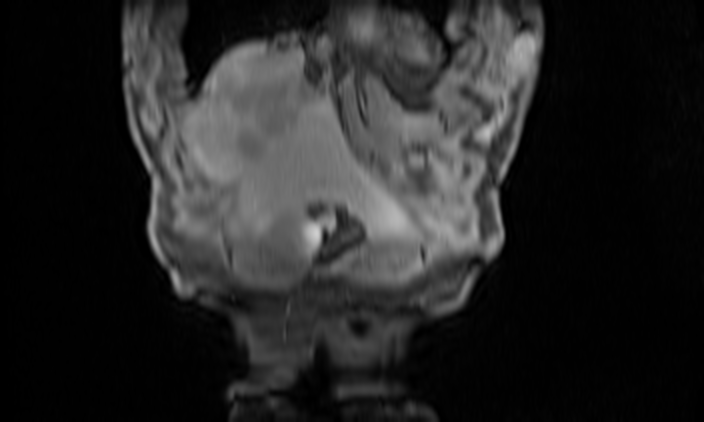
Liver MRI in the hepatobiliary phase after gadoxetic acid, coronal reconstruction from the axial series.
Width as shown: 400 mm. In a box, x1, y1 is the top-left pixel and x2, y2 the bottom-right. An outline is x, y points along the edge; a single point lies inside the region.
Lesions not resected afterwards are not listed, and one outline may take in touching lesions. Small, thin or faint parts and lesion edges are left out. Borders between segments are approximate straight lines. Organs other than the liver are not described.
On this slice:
- Couinaud segment III: outline 372,190 384,190 387,195 394,195 395,204 405,212 407,225 419,235 369,236 363,231 364,222 359,221 348,206 355,200 365,200
- Couinaud segment IV: outline 319,100 323,106 335,106 333,114 337,117 335,125 339,135 347,151 371,180 371,193 365,199 355,199 352,205 318,204
- Couinaud segment VIII: outline 237,42 278,47 299,64 297,88 317,101 316,205 245,210 246,196 232,193 240,184 209,184 208,175 196,167 188,122 180,125 186,120 182,112 187,100 204,93 202,80